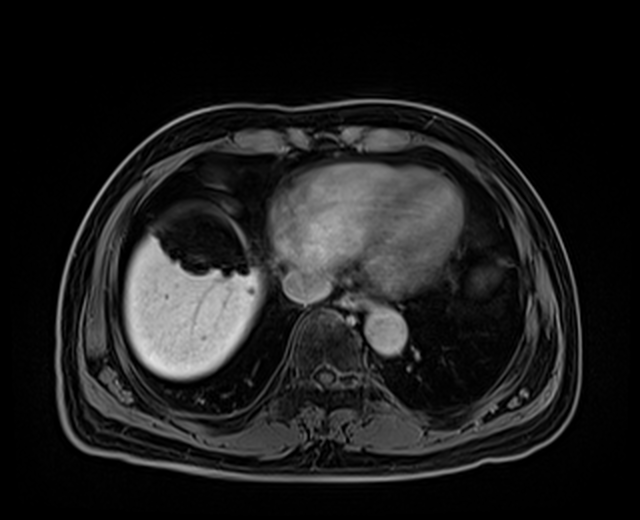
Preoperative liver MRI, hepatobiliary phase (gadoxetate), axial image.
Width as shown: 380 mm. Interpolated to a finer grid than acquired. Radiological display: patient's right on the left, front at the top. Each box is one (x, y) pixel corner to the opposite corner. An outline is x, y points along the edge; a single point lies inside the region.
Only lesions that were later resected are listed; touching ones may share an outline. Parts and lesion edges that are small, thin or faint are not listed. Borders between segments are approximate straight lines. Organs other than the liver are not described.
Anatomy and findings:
- Segment 7: outline 252,282 259,282 253,313 237,343 215,367 189,377 170,377 144,363 130,337 128,312
- Segment 8: outline 150,238 159,244 161,251 172,262 179,264 182,270 190,274 203,276 217,272 226,278 255,274 259,281 147,309 128,311 126,288 130,266 138,248
No resected lesion lies on this slice.